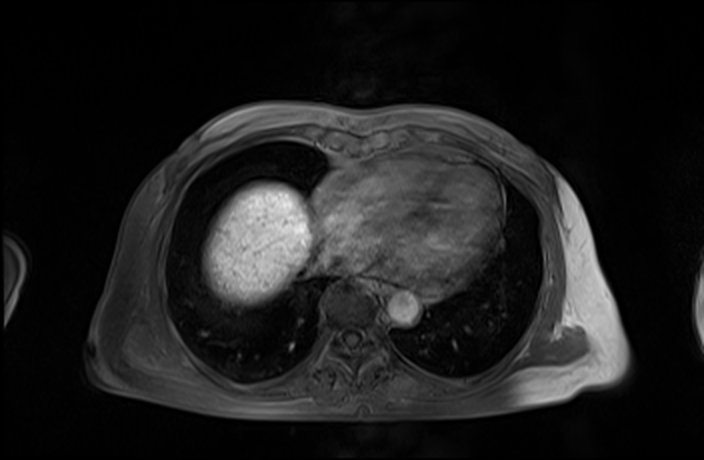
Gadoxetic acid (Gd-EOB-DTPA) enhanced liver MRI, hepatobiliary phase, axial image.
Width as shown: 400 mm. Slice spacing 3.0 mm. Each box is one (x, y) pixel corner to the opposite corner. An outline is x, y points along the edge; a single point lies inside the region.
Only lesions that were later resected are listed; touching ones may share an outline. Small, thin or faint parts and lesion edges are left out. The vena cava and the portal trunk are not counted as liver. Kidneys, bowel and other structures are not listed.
The liver occupies outline 256,184 279,184 301,196 309,222 309,245 303,259 277,289 246,299 224,291 218,285 210,250 226,210 244,190.
No resected lesion lies on this slice.